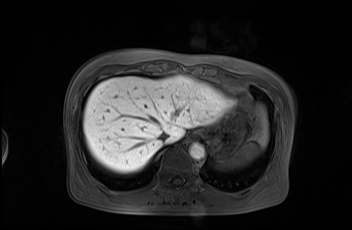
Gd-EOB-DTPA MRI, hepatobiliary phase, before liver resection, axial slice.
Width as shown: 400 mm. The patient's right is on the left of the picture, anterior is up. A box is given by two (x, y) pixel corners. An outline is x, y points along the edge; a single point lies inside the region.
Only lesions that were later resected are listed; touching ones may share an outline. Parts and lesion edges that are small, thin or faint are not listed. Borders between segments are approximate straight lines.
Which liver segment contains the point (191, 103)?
Segment II (left lateral section, superior).
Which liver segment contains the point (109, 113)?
Segment VIII (right anterior section, superior).
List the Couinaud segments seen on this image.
Segments I, II, IV, VII and VIII.
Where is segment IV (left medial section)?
Outline (118, 77) (137, 77) (155, 81) (164, 80) (170, 122) (169, 126) (164, 127) (109, 80).